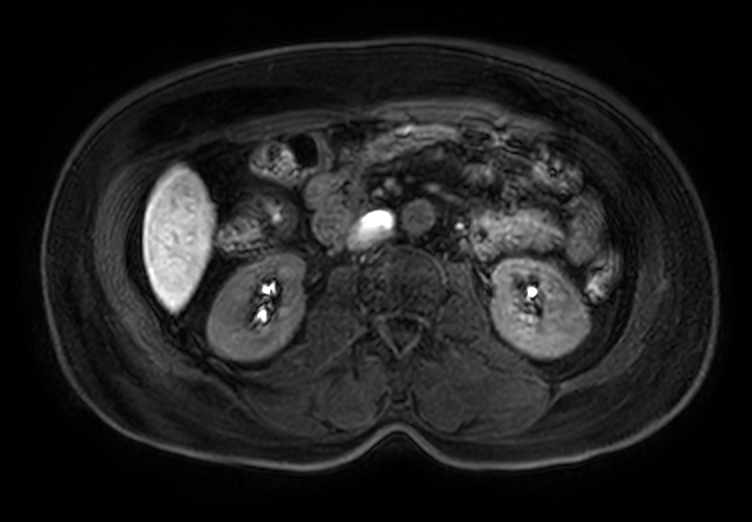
Liver MRI in the hepatobiliary phase after gadoxetic acid, axial slice.
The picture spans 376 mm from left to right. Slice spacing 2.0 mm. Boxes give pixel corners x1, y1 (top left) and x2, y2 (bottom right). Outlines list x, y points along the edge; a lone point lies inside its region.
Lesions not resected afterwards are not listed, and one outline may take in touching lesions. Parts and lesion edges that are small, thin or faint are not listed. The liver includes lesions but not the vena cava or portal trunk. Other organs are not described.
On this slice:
- Liver: x1=144 y1=168 x2=211 y2=309
- Right paraspinal muscle group (erector spinae): x1=246 y1=350 x2=387 y2=433
- Left paraspinal muscle group (erector spinae): x1=412 y1=352 x2=547 y2=431
No lesion that was later resected is cut by this slice.